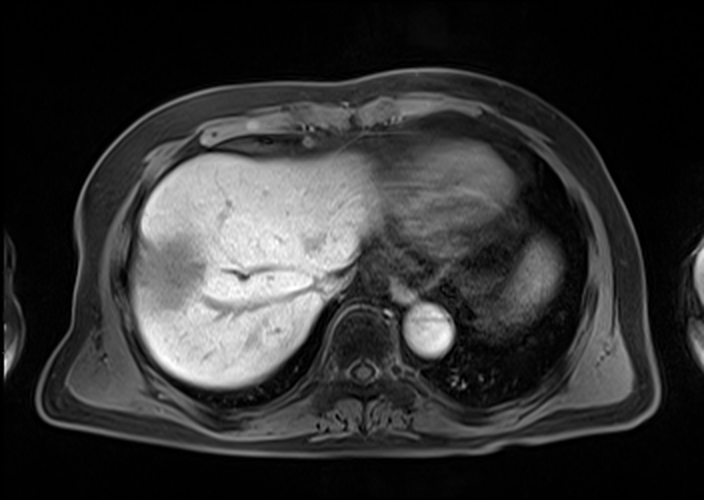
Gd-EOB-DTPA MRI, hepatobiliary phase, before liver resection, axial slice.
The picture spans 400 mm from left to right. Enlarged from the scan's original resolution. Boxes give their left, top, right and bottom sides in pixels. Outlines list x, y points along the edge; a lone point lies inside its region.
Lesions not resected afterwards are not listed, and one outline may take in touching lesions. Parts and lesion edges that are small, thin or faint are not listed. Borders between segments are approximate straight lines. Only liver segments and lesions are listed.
Couinaud segment II is seen at left=314, top=156, right=373, bottom=267. Couinaud segment IV occupies left=142, top=152, right=325, bottom=269. Couinaud segment VII is seen at outline (310, 292) (317, 294) (319, 307) (301, 343) (265, 375) (247, 383) (208, 385) (188, 379) (162, 365) (142, 339) (145, 336) (153, 340). Couinaud segment VIII lies at outline (142, 256) (323, 271) (315, 276) (313, 291) (309, 293) (292, 295) (150, 339) (138, 329) (134, 305) (134, 284) (140, 275). The liver lesion occupies left=144, top=238, right=203, bottom=311, in Couinaud segment VIII, 43 mm across on this slice, hypointense to the surrounding liver.